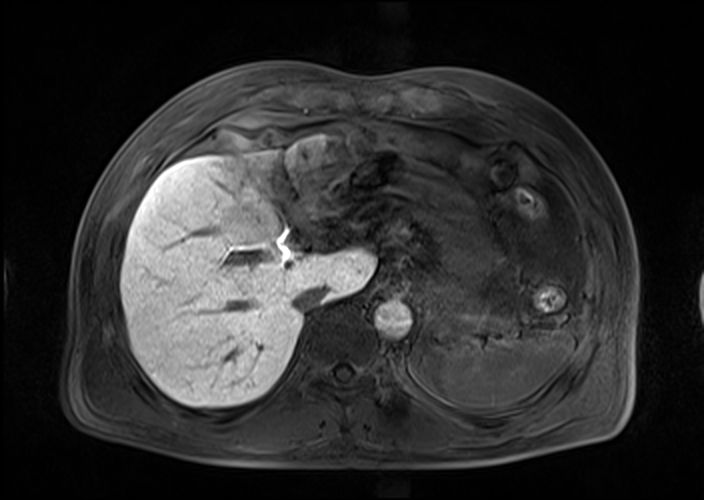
Gadoxetic acid (Gd-EOB-DTPA) enhanced liver MRI, hepatobiliary phase, transverse slice.
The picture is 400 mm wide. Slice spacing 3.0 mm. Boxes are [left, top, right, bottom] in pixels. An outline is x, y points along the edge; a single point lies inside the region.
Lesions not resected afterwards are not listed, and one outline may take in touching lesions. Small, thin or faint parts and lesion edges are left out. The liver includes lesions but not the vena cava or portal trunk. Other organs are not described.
Anatomy and findings:
- Liver: [120, 154, 375, 405]
- Spleen: [438, 338, 565, 403]
No lesion that was later resected is cut by this slice.